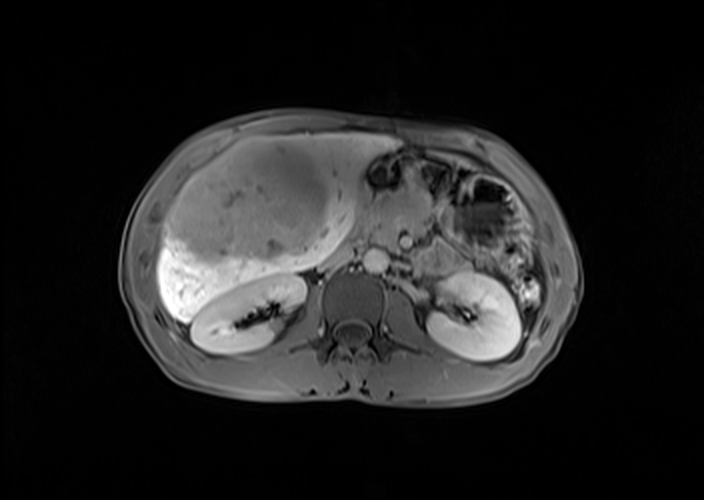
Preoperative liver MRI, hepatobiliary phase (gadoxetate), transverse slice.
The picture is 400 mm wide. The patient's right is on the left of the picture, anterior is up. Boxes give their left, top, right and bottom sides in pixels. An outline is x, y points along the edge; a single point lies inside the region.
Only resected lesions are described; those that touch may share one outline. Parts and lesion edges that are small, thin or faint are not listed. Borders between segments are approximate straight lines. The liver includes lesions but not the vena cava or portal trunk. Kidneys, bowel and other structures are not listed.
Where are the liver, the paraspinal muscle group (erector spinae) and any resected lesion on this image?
Liver: outline (330, 132) (385, 134) (403, 144) (374, 157) (367, 164) (355, 200) (355, 223) (339, 249) (311, 269) (268, 275) (230, 289) (206, 303) (187, 323) (172, 317) (160, 299) (156, 262) (162, 247) (164, 224) (180, 186) (236, 142) (284, 134) and outline (428, 150) (441, 150) (442, 152) (451, 152) (452, 154) (457, 154) (458, 156) (465, 156) (468, 160) (471, 160) (472, 162) (475, 162) (481, 169) (479, 171) (474, 171) (473, 169) (462, 169) (461, 167) (454, 167) (449, 161) (446, 161) (445, 159) (442, 159) (441, 157) (436, 157) (435, 155) (430, 155) (428, 153). Right paraspinal muscle group (erector spinae): (300, 372). The left paraspinal muscle group (erector spinae) occupies outline (396, 354) (425, 358) (440, 366) (489, 370) (495, 376) (495, 383) (459, 395) (400, 397) (390, 393) (387, 397) (374, 397) (368, 389) (368, 380) (360, 373) (360, 364) (364, 360) (373, 360) (387, 366). Liver lesion: outline (294, 138) (305, 146) (331, 192) (319, 241) (303, 253) (278, 255) (271, 259) (235, 251) (228, 251) (215, 261) (198, 259) (174, 235) (170, 223) (172, 208) (182, 203) (184, 192) (206, 173) (212, 160) (232, 148) (262, 140), in Couinaud segments IV, V and VI, measuring 94 mm on this slice, hypointense relative to the liver.